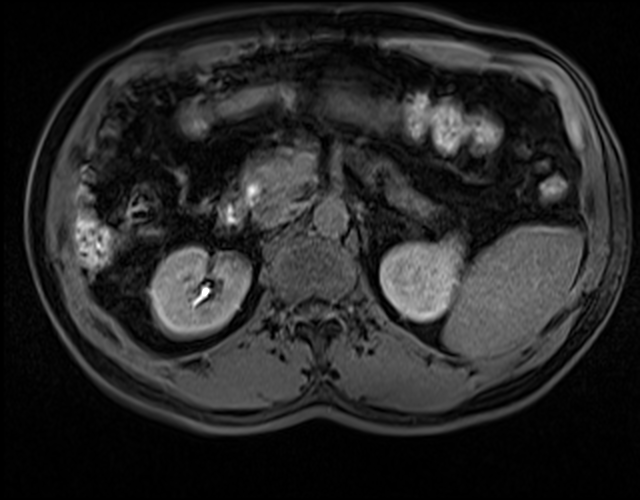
Gd-EOB-DTPA MRI, hepatobiliary phase, before liver resection, axial image.
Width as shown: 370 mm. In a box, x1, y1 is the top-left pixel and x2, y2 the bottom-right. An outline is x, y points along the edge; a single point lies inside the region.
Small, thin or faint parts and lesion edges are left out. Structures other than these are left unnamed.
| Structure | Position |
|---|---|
| spleen | x1=444 y1=230 x2=579 y2=357 |
| right paraspinal muscle group | x1=174 y1=332 x2=313 y2=405 |
| left paraspinal muscle group | x1=326 y1=330 x2=475 y2=403 |